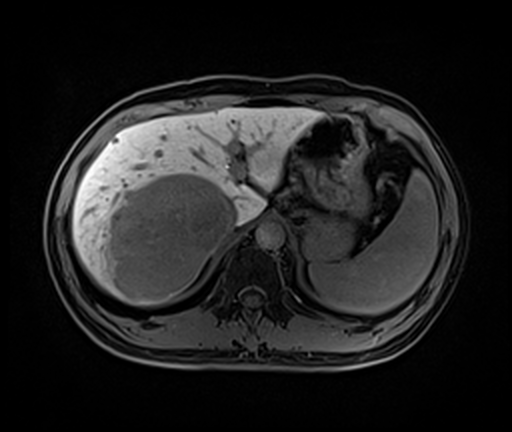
Liver MRI in the hepatobiliary phase after gadoxetic acid, transverse slice.
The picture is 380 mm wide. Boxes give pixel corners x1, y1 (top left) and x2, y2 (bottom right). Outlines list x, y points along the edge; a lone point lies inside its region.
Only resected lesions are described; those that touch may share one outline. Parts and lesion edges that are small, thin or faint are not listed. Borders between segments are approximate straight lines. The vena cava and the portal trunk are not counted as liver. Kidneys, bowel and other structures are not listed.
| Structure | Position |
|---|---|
| liver | x1=74 y1=108 x2=319 y2=303 |
| spleen | outline 416,170 423,172 433,182 437,198 437,253 425,279 409,297 383,311 358,313 332,305 312,283 310,264 345,264 377,244 396,219 406,199 408,184 |
| liver lesion | x1=104 y1=174 x2=235 y2=303; lying in Couinaud segment VII with extension into Couinaud segment VIII; measuring 109 mm on this slice; hypointense relative to the liver |